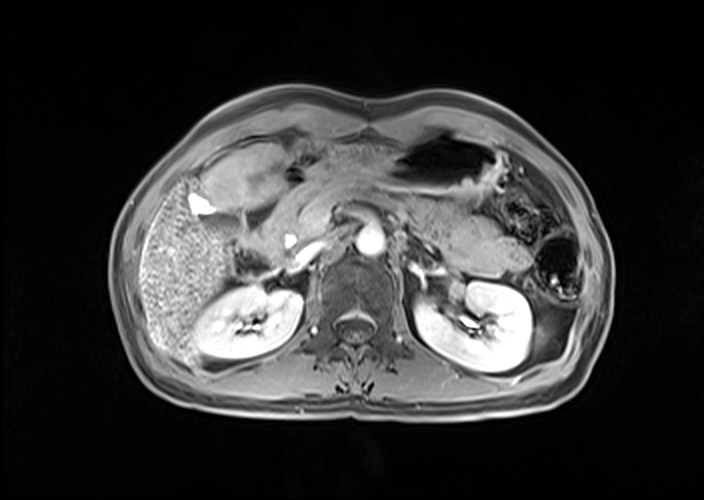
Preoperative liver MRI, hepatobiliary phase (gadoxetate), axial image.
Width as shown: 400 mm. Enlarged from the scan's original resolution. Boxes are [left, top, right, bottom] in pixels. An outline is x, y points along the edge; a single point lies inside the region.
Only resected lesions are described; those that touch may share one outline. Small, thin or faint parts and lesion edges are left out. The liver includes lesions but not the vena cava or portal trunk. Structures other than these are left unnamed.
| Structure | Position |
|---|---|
| liver | point (179, 259) and box [200, 142, 285, 209] and point (323, 149) |
| right back muscle group (paraspinal) | [222, 356, 349, 395] |
| left back muscle group (paraspinal) | [358, 360, 493, 399] |
| focal liver lesion | [200, 142, 285, 209]; 55 mm across on this slice |